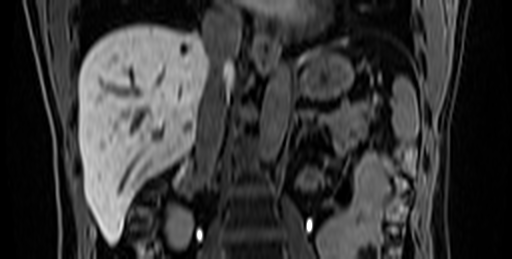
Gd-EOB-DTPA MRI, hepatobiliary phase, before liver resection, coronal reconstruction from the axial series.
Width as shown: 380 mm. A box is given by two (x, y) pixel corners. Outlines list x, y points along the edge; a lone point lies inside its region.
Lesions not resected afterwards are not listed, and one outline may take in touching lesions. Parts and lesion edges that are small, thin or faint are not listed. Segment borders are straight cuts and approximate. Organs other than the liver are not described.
Couinaud segment I occupies outline (226, 61) (231, 61) (235, 74) (233, 87) (229, 95) (224, 87) (224, 78) (222, 75). Couinaud segment V lies at outline (80, 105) (197, 106) (193, 140) (189, 148) (164, 169) (159, 169) (154, 177) (149, 177) (141, 183) (123, 215) (116, 242) (109, 242) (102, 233) (102, 227) (86, 197) (84, 163) (80, 148). Couinaud segment VIII: outline (129, 24) (160, 24) (162, 28) (172, 28) (174, 32) (192, 32) (201, 41) (203, 55) (207, 61) (207, 75) (198, 105) (80, 104) (80, 74) (90, 49) (109, 32) (117, 32) (119, 28) (127, 28).
No resected lesion lies on this slice.